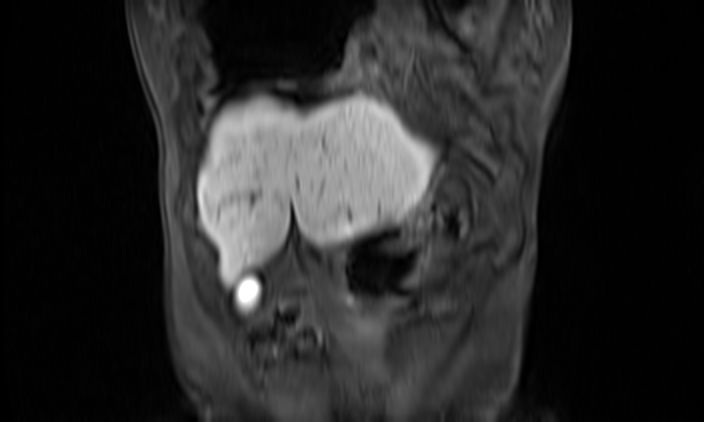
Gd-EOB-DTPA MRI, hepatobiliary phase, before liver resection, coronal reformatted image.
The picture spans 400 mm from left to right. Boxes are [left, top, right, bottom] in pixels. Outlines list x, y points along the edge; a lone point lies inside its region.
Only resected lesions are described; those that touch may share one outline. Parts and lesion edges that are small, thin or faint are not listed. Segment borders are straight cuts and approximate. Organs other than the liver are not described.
Couinaud segment II lies at outline 349,95 370,95 373,100 382,100 389,111 395,112 401,127 416,132 420,142 435,149 431,157 310,157 314,141 312,127 316,125 320,111 324,106 336,106 339,100 346,100. Couinaud segment III lies at outline 309,158 434,158 435,162 427,188 400,221 382,221 374,231 363,231 360,236 353,236 350,242 325,242 322,247 315,247 308,236 302,235 292,204. Couinaud segment IV: outline 249,100 266,100 295,116 319,114 281,246 227,284 220,267 222,249 202,225 202,211 214,177 218,122.
No lesion that was later resected is cut by this slice.